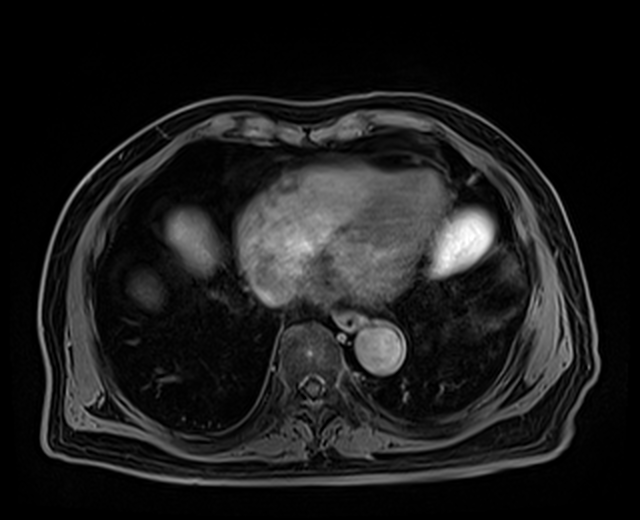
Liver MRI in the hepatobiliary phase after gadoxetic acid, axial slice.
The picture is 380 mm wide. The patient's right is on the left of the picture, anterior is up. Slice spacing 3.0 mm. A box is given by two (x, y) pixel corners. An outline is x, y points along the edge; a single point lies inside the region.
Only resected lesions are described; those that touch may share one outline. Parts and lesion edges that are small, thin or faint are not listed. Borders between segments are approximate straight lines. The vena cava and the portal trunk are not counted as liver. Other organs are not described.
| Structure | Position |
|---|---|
| liver | (164, 208)-(211, 263) and (432, 208)-(493, 277) |